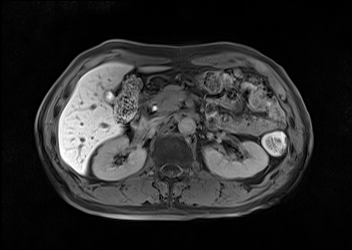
Preoperative liver MRI, hepatobiliary phase (gadoxetate), axial slice.
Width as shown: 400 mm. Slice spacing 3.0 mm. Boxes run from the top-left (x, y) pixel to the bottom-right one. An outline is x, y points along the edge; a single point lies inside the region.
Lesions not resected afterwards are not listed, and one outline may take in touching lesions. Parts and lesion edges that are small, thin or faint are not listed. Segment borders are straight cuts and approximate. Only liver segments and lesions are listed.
Located structures:
- Segment IV (left medial section): outline 113,62 123,62 134,65 120,79 115,89 103,89 84,75 94,68
- Segment V (right anterior section, inferior): outline 82,76 84,76 103,90 102,100 112,108 114,119 121,125 122,129 111,130 59,145 58,128 60,115
- Segment VI (right posterior section, inferior): outline 121,130 123,130 121,135 101,142 90,154 86,164 85,174 80,174 60,157 59,146 61,145 111,131